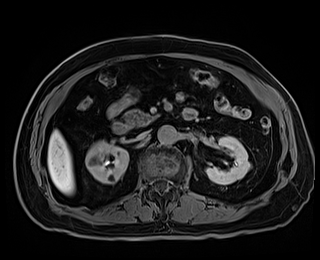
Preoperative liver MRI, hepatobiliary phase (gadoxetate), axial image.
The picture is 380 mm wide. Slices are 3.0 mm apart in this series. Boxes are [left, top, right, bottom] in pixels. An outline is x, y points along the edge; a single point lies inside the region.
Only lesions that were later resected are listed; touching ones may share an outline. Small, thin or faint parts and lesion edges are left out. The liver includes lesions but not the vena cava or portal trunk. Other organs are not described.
The liver occupies [48, 129, 75, 194]. The right back muscle group (paraspinal) is seen at [93, 199, 158, 222]. The left back muscle group (paraspinal) lies at [167, 196, 235, 224].
This slice passes through no resected lesion.